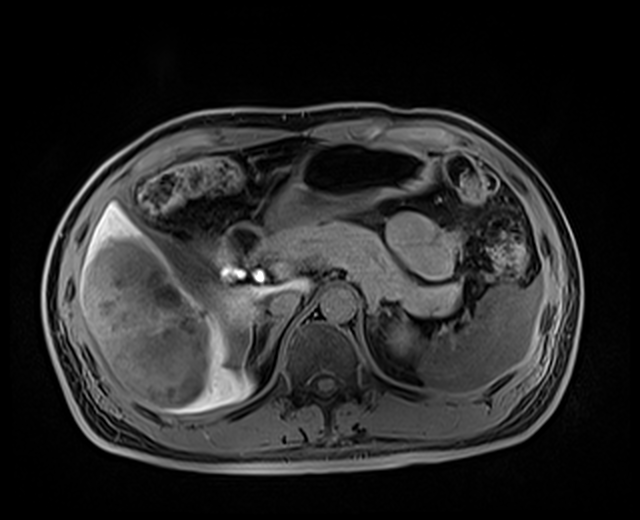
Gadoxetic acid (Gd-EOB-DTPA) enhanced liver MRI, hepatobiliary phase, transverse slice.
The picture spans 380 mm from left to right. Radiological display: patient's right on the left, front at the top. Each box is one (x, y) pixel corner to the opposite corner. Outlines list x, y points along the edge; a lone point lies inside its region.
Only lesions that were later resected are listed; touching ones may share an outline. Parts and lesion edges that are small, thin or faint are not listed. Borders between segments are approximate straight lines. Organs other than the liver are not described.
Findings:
- Segment V (right anterior section, inferior): outline 110,204 117,206 139,235 155,246 175,281 209,317 90,329 82,307 82,276 96,228
- Segment VI (right posterior section, inferior): outline 202,318 211,318 221,332 225,348 223,365 234,376 247,378 251,391 237,401 201,411 166,411 136,399 122,385 92,335 96,330
- Lesion: outline 108,236 131,236 147,244 177,289 193,302 196,310 203,308 207,312 211,377 207,389 195,403 177,409 158,409 136,399 122,385 94,339 84,309 82,282 84,268; lying in segments V and VI; measuring 112 mm on this slice; hypointense relative to the liver